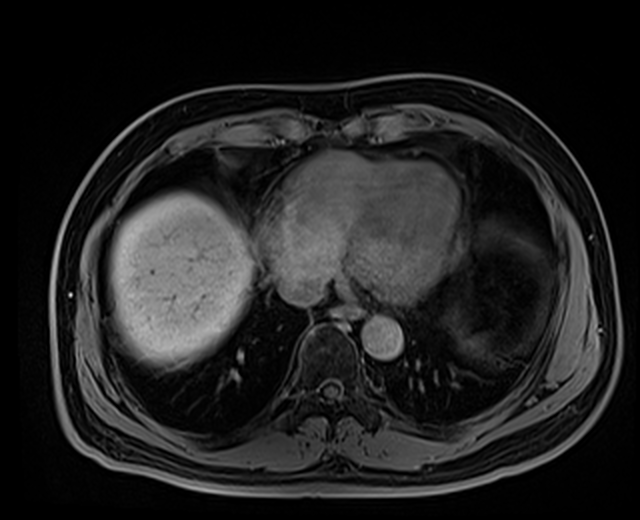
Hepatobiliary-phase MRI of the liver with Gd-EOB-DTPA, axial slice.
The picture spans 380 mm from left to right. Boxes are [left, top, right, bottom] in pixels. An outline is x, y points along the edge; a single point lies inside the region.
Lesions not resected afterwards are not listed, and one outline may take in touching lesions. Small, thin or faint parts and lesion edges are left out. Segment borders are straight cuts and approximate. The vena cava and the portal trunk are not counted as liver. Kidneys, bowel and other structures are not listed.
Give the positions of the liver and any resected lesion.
The liver lies at outline 172,194 191,194 215,206 243,234 251,269 239,311 219,339 185,361 160,363 140,357 126,337 116,311 112,258 122,228 148,204.
This slice passes through no resected lesion.